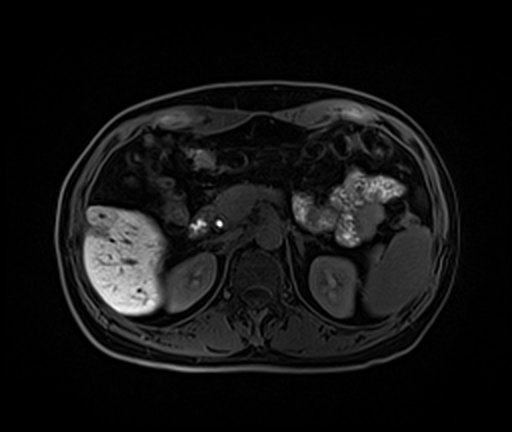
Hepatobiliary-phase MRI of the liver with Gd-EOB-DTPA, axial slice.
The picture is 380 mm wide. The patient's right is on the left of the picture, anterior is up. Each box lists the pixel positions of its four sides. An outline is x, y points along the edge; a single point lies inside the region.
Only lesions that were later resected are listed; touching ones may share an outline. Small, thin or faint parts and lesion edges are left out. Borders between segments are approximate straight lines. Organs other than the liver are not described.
S5 occupies left=84, top=206, right=161, bottom=265. S6 is seen at left=86, top=262, right=159, bottom=313. The hepatic lesion is seen at left=90, top=226, right=109, bottom=239, located in S5, longest diameter 16 mm here, hypointense to the surrounding liver.